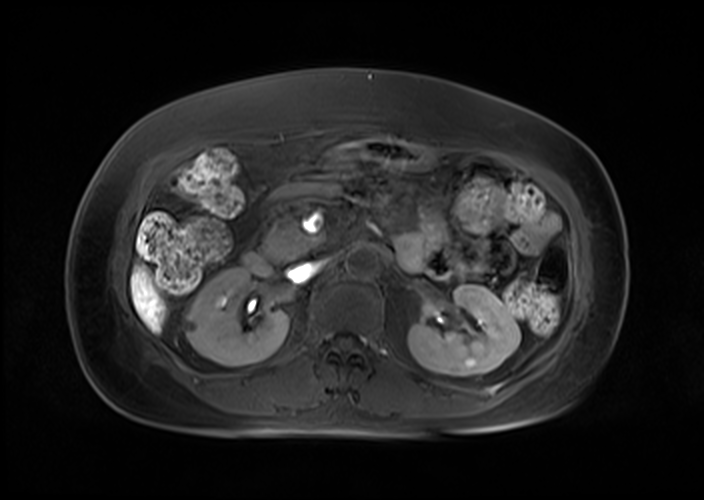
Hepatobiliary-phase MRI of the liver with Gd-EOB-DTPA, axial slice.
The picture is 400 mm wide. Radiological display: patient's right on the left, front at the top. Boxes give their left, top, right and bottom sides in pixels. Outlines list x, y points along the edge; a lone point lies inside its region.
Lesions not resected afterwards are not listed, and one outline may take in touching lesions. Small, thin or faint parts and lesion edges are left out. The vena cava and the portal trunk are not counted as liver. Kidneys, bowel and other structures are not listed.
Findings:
- Liver: left=130, top=262, right=167, bottom=335
- Right paraspinal musculature: (298, 385)
- Left paraspinal musculature: left=350, top=364, right=479, bottom=417
No resected lesion lies on this slice.